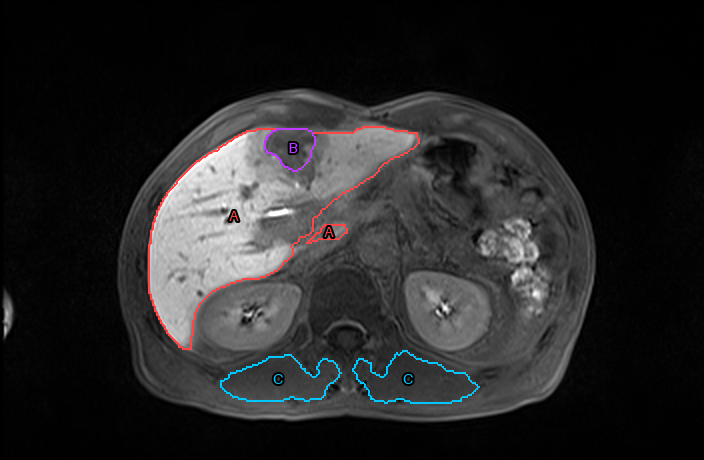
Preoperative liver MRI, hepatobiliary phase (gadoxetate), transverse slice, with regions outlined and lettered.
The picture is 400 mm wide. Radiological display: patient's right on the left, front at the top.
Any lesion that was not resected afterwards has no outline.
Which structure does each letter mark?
A: liver
B: focal liver lesion (later resected)
C: back muscle group (paraspinal)